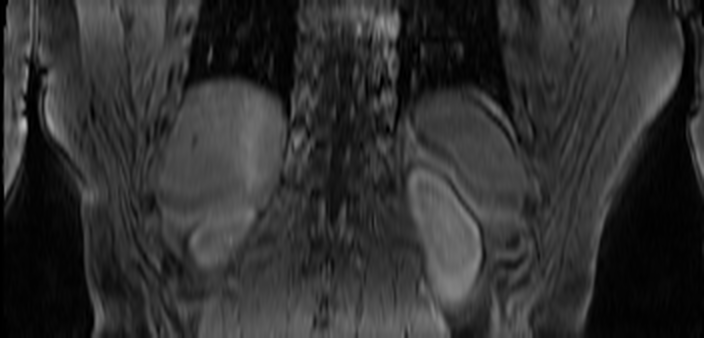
Gd-EOB-DTPA MRI, hepatobiliary phase, before liver resection, coronal reconstruction from the axial series.
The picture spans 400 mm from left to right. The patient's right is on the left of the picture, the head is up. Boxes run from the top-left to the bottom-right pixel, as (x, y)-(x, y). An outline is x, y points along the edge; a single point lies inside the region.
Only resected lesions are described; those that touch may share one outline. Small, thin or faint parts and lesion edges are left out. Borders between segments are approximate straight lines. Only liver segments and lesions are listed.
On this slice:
- S6: outline (169, 142) (285, 143) (285, 151) (269, 186) (269, 194) (262, 200) (215, 200) (212, 205) (197, 205) (198, 221) (191, 221) (188, 226) (173, 226) (164, 215) (158, 188) (160, 159)
- S7: outline (195, 90) (256, 90) (265, 100) (276, 100) (283, 117) (281, 135) (287, 141) (171, 142) (168, 128) (174, 125)
- Lesion: outline (195, 90) (256, 90) (261, 100) (276, 100) (283, 117) (283, 151) (269, 194) (260, 200) (193, 205) (199, 220) (173, 226) (168, 217) (174, 207) (162, 204) (158, 170) (176, 141) (176, 117); located in S6 and S7; longest diameter 92 mm here